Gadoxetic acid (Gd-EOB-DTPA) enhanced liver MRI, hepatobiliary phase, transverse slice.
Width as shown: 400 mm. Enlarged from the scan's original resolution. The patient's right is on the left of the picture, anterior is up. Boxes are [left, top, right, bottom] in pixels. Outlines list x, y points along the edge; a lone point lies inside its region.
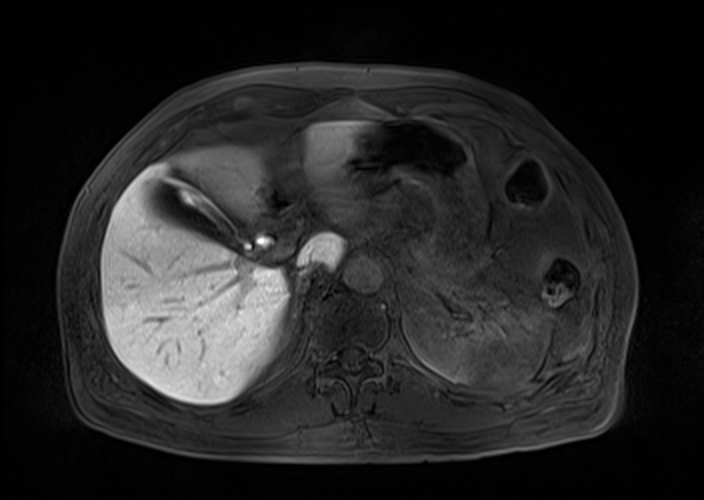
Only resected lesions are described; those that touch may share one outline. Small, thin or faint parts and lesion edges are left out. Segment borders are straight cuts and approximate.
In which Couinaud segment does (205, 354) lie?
Segment 6.
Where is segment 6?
Outline 282,282 287,297 279,312 269,357 241,391 225,401 192,403 166,395 126,367 112,347 108,328.
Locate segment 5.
Outline 140,174 149,180 147,201 160,220 217,244 248,264 279,270 283,281 108,327 102,297 104,238 118,200.
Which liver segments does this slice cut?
Segments 1, 3, 4, 5 and 6.